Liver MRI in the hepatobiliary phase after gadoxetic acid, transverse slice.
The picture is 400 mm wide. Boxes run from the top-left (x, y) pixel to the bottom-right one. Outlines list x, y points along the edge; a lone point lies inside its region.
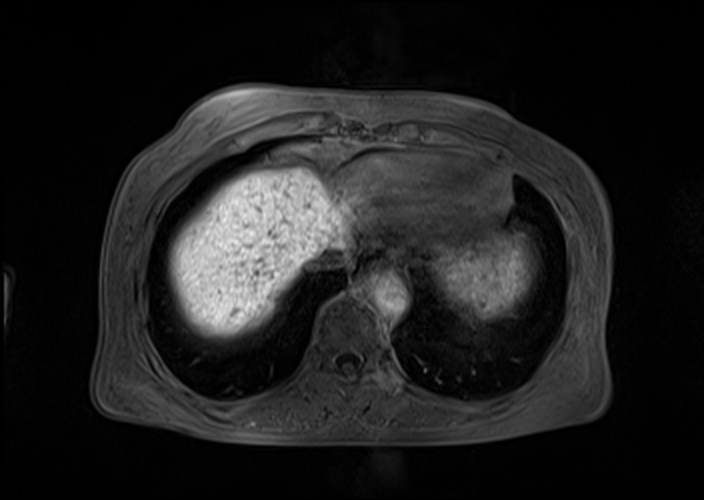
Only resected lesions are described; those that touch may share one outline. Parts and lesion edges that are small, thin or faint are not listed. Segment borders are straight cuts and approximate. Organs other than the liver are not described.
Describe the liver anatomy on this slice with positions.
S2 lies at outline 338,204 345,204 349,208 349,219 345,228 345,235 341,241 334,239 336,237 336,206 and outline 518,230 523,230 533,242 531,283 521,299 493,317 482,317 473,307 458,303 442,285 442,256 458,250 485,250. S4: outline 294,168 313,174 335,202 335,237 323,247 312,243 240,181 254,172. S7 lies at outline 282,268 297,269 275,294 271,309 259,321 233,333 210,333 198,327 182,307 174,277. S8: outline 236,180 245,184 319,249 299,267 174,275 172,254 178,238 212,198.
No resected lesion lies on this slice.